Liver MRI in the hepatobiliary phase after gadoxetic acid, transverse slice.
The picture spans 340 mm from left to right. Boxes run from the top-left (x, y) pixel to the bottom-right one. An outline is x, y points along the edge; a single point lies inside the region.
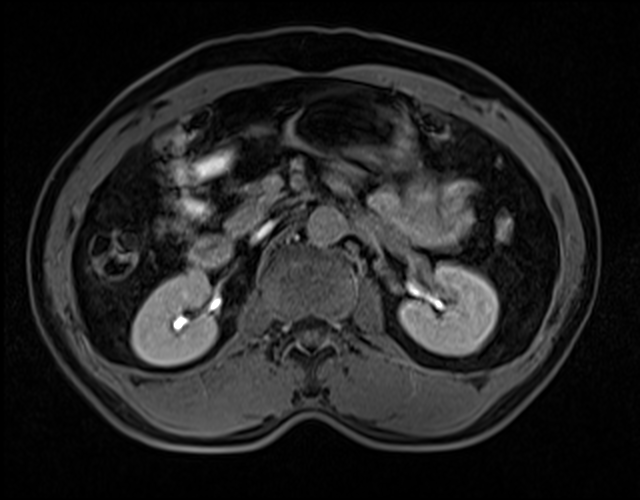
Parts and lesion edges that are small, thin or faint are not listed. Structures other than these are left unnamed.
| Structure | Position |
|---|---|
| right back muscle group (paraspinal) | (138, 356) to (307, 433) |
| left back muscle group (paraspinal) | (320, 356) to (481, 433) |